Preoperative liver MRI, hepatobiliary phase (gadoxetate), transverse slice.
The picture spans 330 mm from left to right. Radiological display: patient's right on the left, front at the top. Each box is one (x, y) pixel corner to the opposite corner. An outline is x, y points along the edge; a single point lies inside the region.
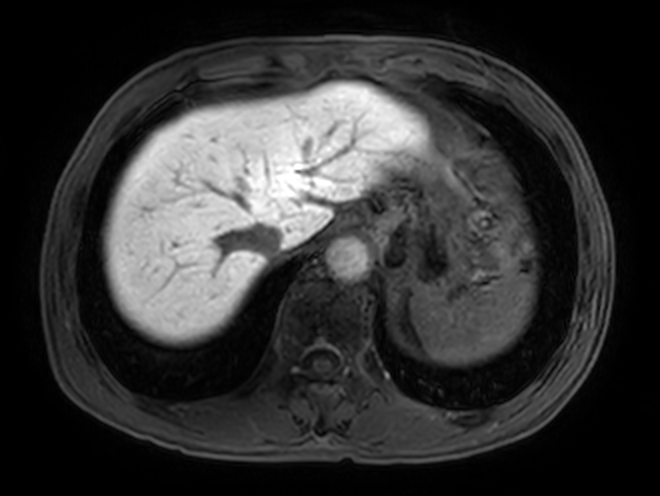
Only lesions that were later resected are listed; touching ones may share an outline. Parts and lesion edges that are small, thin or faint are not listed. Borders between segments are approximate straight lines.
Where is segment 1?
Outline 282,200 313,200 327,204 331,208 331,219 305,241 293,247 282,247 280,232 264,223 266,212.
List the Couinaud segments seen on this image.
Segments 1, 2, 4, 7 and 8.
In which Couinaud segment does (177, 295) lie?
Segment 7.
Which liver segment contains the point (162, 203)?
Segment 8.
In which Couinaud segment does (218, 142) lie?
Segment 4.